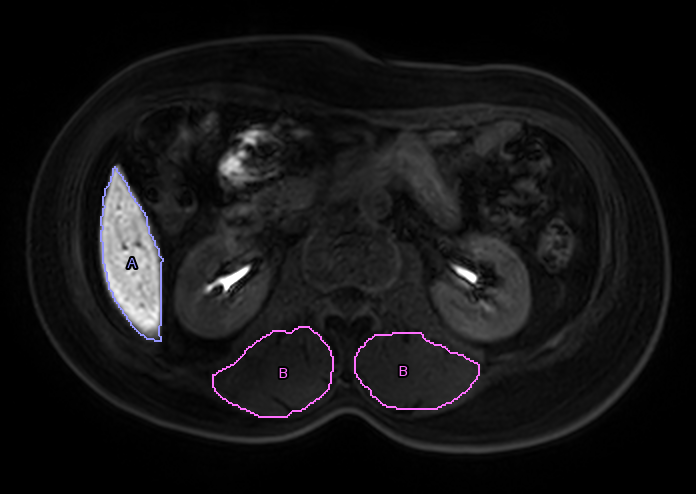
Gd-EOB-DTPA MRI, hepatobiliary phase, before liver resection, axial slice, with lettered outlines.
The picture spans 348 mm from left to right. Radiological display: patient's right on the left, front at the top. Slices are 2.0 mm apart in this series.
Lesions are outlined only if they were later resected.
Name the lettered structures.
A: liver
B: paraspinal muscle group (erector spinae)